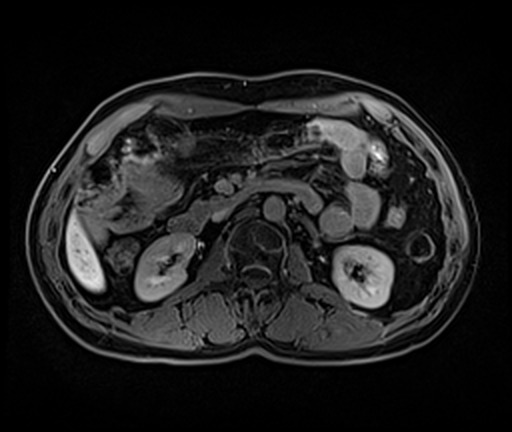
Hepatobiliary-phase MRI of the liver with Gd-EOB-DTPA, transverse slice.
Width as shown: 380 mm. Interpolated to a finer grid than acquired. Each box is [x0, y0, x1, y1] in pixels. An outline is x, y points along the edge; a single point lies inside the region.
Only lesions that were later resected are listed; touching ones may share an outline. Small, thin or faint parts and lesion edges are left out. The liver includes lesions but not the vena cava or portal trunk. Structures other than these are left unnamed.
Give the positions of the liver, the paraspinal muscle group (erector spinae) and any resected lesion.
The liver is seen at [66, 214, 103, 289]. Paraspinal muscle group (erector spinae): [132, 292, 245, 347] and [258, 300, 279, 323] and [266, 298, 379, 347].